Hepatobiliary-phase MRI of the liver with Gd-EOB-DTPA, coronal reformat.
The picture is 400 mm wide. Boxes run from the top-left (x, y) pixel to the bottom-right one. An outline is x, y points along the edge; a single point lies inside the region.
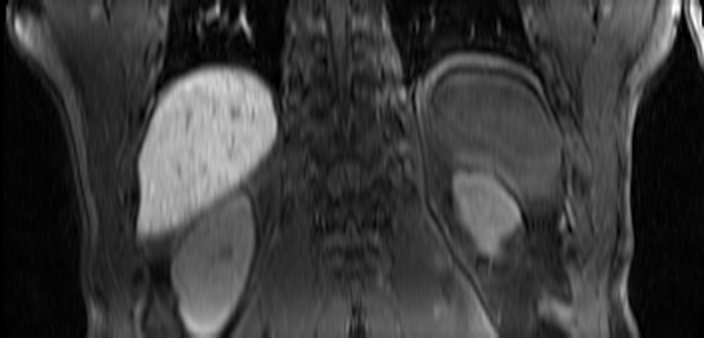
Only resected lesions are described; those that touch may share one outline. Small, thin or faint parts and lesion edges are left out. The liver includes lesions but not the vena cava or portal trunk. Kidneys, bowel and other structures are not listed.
{"liver": "outline 237,63 241,64 245,74 252,74 269,91 275,117 271,146 257,159 254,168 210,205 197,210 186,221 179,221 168,231 159,231 156,237 141,237 138,230 142,199 140,154 162,96 187,74 202,74 205,69 234,69", "spleen": "outline 459,74 510,79 551,122 557,149 553,178 557,183 549,186 549,194 530,194 528,189 509,184 490,152 457,152 446,141 438,96 448,80"}
No resected lesion lies on this slice.